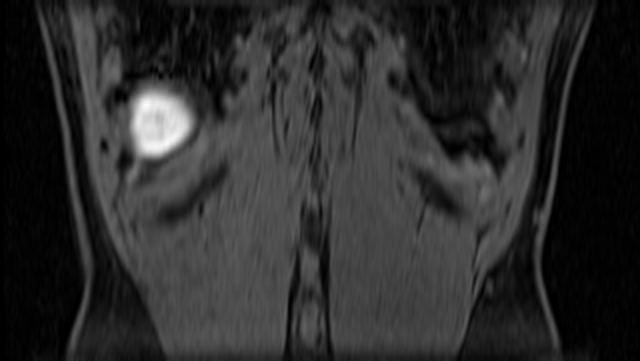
Gadoxetic acid (Gd-EOB-DTPA) enhanced liver MRI, hepatobiliary phase, coronal reformat.
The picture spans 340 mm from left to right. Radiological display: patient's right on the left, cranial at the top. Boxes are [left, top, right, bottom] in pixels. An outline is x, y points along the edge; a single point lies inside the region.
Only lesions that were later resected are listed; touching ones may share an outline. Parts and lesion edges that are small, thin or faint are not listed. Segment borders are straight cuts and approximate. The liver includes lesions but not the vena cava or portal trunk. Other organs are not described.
Liver: [134, 96, 187, 151].
No lesion that was later resected is cut by this slice.